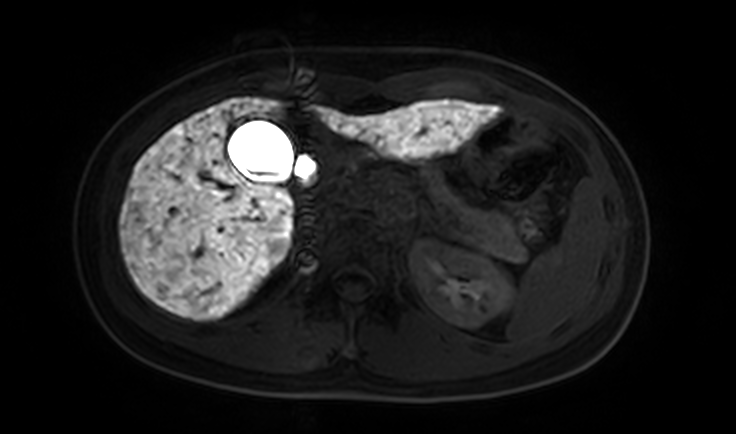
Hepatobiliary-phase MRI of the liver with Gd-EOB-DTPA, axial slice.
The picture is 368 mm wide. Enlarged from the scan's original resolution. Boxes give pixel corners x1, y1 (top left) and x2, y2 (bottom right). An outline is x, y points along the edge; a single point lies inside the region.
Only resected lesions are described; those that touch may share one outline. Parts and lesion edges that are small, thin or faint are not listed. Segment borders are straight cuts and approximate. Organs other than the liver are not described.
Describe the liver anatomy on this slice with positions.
Segment III (left lateral section, inferior) is seen at outline 422,100 457,100 482,108 489,106 499,110 501,117 470,139 463,149 425,161 404,161 382,157 369,139 350,139 328,131 326,122 314,115 316,110 329,108 348,118 367,120. Segment IV (left medial section): outline 246,98 265,100 273,104 281,113 279,111 256,111 255,113 248,113 247,115 242,115 230,121 226,117 226,114 220,109 220,106 227,106 228,104 233,104 238,100 245,100. Segment V (right anterior section, inferior): outline 212,108 219,108 231,122 221,144 225,161 246,182 271,182 285,190 291,204 291,221 120,247 118,216 134,168 178,124. Segment VI (right posterior section, inferior) is seen at outline 286,222 291,222 291,231 281,261 263,281 255,284 243,303 227,315 207,321 172,313 148,297 132,279 120,249.
No resected lesion lies on this slice.